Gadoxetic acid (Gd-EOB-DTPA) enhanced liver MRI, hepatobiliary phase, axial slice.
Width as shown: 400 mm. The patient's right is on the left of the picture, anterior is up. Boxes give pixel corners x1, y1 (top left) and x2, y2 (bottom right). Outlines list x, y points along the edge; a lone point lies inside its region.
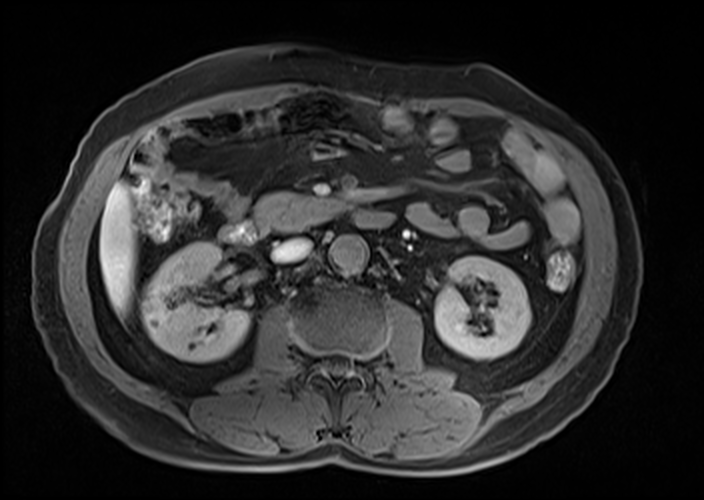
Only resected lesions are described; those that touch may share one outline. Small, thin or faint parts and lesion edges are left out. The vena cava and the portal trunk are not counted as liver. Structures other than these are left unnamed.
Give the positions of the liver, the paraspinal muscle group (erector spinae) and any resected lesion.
The liver lies at x1=100 y1=180 x2=133 y2=317. The right paraspinal muscle group (erector spinae) is seen at x1=194 y1=386 x2=329 y2=455. The left paraspinal muscle group (erector spinae) lies at x1=344 y1=392 x2=481 y2=457.